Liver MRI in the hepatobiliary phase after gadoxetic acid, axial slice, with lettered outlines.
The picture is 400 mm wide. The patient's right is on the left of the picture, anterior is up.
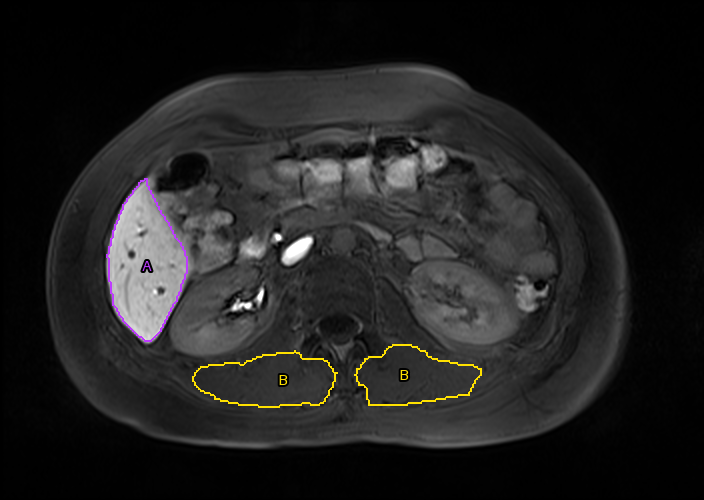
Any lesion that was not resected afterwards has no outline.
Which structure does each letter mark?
A: liver
B: paraspinal musculature